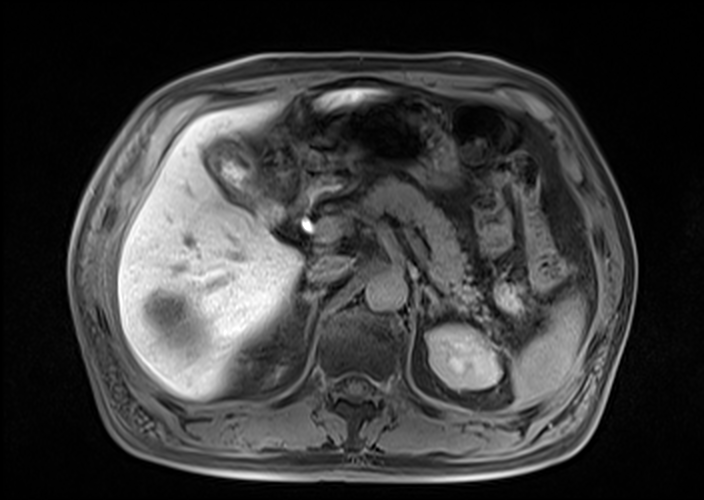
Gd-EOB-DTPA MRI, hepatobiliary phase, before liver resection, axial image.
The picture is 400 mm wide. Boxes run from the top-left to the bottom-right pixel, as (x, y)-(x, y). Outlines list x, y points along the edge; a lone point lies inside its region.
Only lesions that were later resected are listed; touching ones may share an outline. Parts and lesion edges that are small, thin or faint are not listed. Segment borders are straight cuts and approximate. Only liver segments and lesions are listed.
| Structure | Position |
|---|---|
| segment 3 | outline (336, 90) (365, 90) (367, 93) (357, 101) (342, 103) (341, 105) (336, 105) (335, 107) (322, 107) (318, 103) (318, 100) (322, 96) (325, 96) (330, 92) (335, 92) |
| segment 4 | outline (260, 104) (271, 104) (273, 111) (253, 127) (212, 135) (200, 121) (200, 118) (214, 112) |
| segment 5 | outline (196, 120) (213, 136) (199, 144) (199, 157) (207, 175) (226, 202) (245, 210) (280, 244) (297, 254) (299, 267) (293, 281) (118, 281) (120, 260) (130, 230) (170, 150) |
| segment 6 | outline (118, 282) (291, 282) (291, 285) (277, 311) (244, 335) (231, 350) (229, 373) (221, 387) (211, 395) (186, 399) (170, 393) (132, 355) (120, 319) |
| lesion | outline (156, 284) (181, 288) (185, 297) (201, 310) (203, 325) (197, 337) (183, 349) (160, 341) (140, 317) (140, 300) (146, 290); in segment 6; measuring 40 mm on this slice; hypointense relative to the liver |